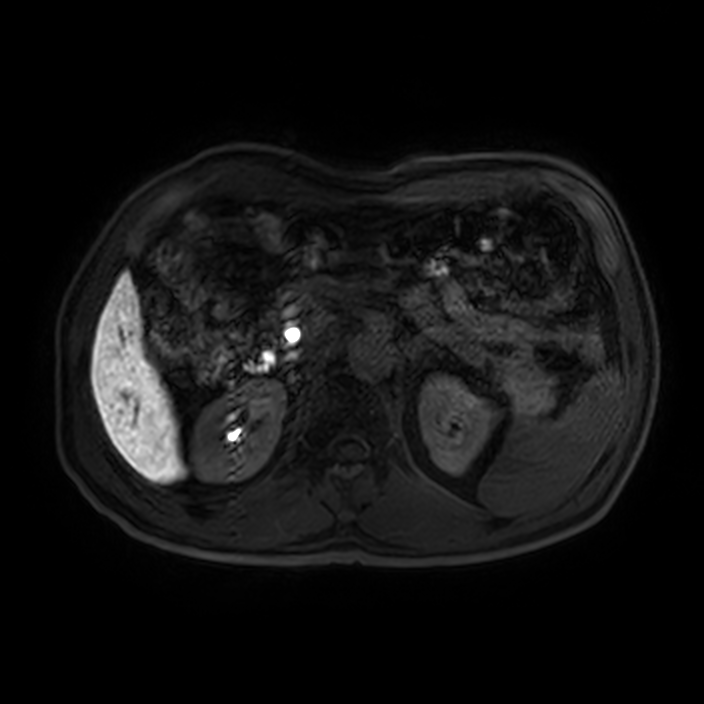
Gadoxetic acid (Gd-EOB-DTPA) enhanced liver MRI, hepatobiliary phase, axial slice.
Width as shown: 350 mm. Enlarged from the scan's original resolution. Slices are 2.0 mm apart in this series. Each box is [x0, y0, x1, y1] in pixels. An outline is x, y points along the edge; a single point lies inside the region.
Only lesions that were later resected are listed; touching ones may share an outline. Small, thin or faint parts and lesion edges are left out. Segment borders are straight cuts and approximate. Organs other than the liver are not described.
Located structures:
- Segment V: (119, 368)
- Segment VI: (140, 425)
This slice passes through no resected lesion.